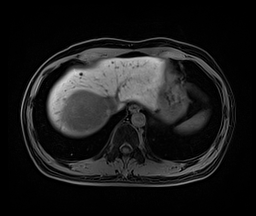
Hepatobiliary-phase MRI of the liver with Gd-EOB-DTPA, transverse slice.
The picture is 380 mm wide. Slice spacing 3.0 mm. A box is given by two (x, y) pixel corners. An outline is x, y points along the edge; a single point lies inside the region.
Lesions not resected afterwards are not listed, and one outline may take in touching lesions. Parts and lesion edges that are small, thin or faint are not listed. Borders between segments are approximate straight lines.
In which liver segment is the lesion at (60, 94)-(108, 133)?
Segment VII, extending into segment VIII.
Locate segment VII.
Outline (49, 100) (58, 100) (79, 104) (108, 107) (108, 116) (106, 121) (100, 127) (91, 132) (81, 135) (69, 134) (58, 128) (53, 123) (49, 114).
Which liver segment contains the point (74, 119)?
Segment VII.
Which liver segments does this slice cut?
Segments II, IV, VII and VIII.